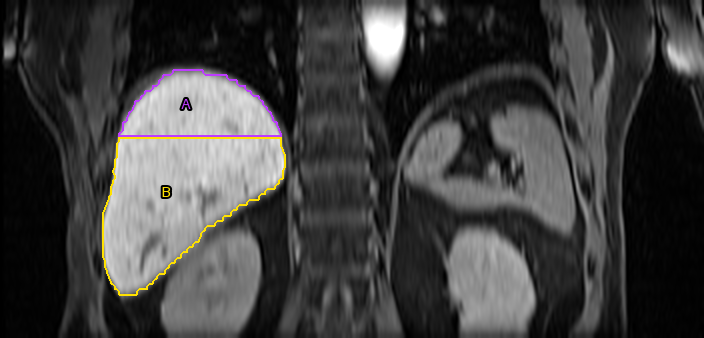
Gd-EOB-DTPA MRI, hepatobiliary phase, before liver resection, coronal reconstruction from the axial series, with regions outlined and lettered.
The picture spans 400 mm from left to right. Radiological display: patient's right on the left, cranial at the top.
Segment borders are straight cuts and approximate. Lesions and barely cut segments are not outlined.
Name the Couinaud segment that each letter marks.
A: segment VII
B: segment VI